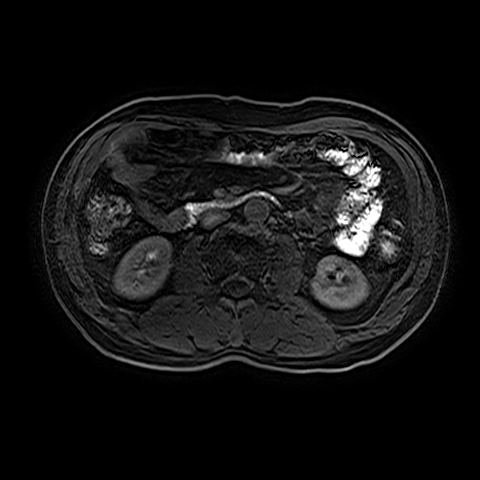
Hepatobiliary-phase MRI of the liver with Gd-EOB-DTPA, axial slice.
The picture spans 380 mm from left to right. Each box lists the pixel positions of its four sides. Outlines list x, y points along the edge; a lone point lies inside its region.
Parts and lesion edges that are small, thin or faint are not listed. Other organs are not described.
The right paraspinal muscle group is seen at left=139, top=300, right=234, bottom=351. The left paraspinal muscle group occupies left=242, top=310, right=336, bottom=355.